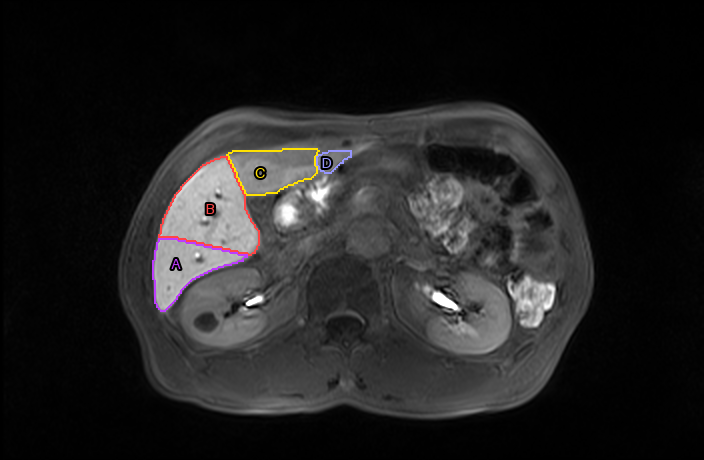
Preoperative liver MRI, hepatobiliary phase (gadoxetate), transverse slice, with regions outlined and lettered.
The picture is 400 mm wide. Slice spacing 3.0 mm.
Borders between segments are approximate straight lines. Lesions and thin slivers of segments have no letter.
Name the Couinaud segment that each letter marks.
A: segment VI
B: segment V
C: segment IV
D: segment III